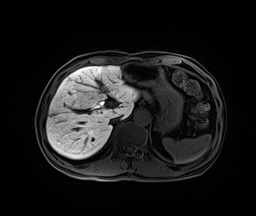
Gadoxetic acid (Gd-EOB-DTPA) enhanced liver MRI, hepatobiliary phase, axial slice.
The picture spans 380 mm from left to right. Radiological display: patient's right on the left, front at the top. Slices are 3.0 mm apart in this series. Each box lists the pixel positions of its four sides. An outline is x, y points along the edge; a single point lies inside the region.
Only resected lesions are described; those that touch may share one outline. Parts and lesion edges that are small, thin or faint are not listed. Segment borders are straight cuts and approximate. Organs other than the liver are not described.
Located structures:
- Segment I (caudate lobe): (125, 109)
- Segment III (left lateral section, inferior): (111, 75)
- Segment IV (left medial section): (84, 81)
- Segment VII (right posterior section, superior): (79, 141)
- Segment VIII (right anterior section, superior): (67, 108)
- Lesion: left=48, top=112, right=57, bottom=118; located in segment VIII; longest diameter 16 mm here; hypointense to the surrounding liver